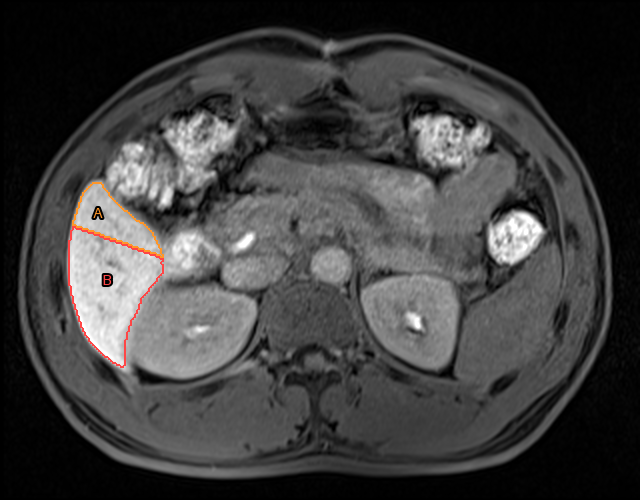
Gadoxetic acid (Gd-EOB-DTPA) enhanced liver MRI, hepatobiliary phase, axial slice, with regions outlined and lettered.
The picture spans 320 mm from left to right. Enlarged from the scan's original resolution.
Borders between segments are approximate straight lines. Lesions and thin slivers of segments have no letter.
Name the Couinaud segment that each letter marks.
A: S5
B: S6